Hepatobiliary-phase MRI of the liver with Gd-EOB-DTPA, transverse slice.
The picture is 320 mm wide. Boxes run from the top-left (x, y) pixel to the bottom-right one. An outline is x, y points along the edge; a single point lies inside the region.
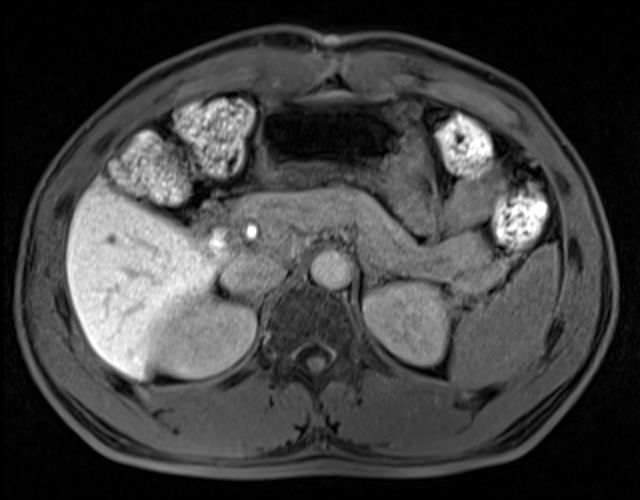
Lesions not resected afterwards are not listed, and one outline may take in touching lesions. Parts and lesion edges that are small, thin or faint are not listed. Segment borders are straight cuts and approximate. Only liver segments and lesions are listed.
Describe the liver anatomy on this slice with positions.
Segment V: outline 96,180 101,180 112,194 177,228 211,262 211,269 74,227 74,212. Segment VI occupies outline 72,226 211,270 209,281 201,289 184,295 155,328 141,377 128,375 108,363 92,347 80,323 68,285 68,240.